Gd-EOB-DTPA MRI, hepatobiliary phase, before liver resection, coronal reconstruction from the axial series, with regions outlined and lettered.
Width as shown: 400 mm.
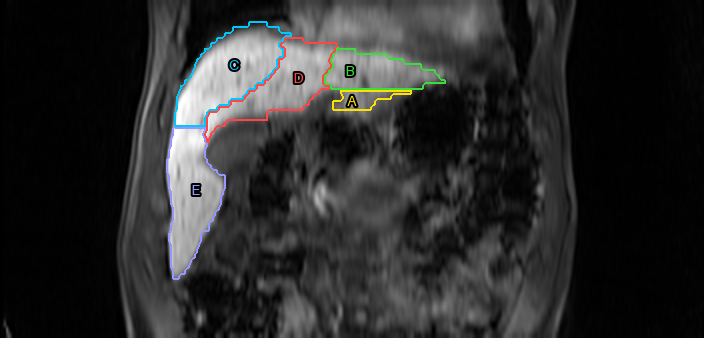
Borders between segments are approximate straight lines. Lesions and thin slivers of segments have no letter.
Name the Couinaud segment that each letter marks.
A: segment III
B: segment II
C: segment VIII
D: segment IV
E: segment V